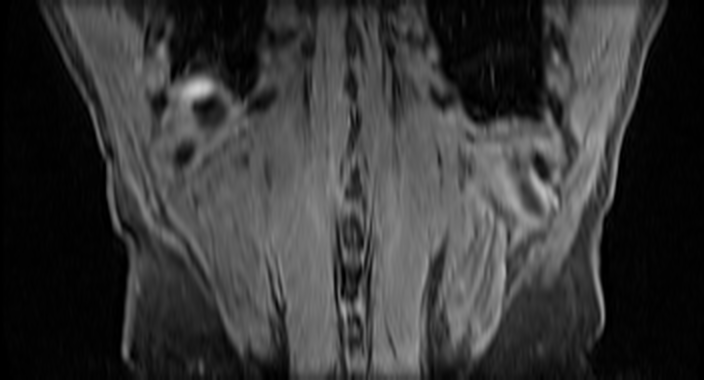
Gadoxetic acid (Gd-EOB-DTPA) enhanced liver MRI, hepatobiliary phase, coronal reformat.
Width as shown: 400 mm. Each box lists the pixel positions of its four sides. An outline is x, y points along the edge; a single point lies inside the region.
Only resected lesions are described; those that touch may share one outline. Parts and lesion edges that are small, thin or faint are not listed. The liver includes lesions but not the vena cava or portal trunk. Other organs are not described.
Anatomy and findings:
- Liver: outline (181, 79) (183, 80) (184, 84) (186, 83) (186, 80) (189, 84) (191, 79) (202, 79) (205, 88) (207, 90) (209, 84) (211, 85) (211, 88) (207, 90) (206, 94) (199, 94) (196, 99) (177, 99) (172, 91) (180, 88)
No lesion that was later resected is cut by this slice.